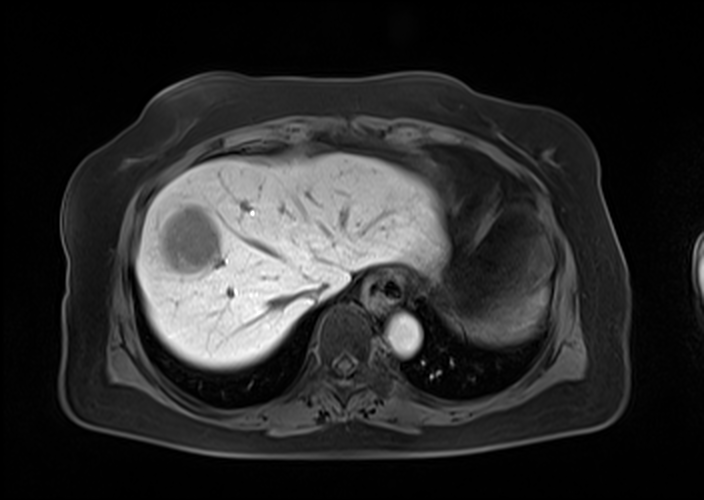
Preoperative liver MRI, hepatobiliary phase (gadoxetate), transverse slice.
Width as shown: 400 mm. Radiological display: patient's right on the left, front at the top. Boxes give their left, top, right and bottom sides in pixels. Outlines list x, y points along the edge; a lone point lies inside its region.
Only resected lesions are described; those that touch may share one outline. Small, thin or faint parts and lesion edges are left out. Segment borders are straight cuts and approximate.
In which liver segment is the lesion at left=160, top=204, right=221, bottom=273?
S8.
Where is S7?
Outline (298, 296) (309, 302) (307, 309) (277, 343) (251, 361) (225, 367) (202, 365) (186, 359) (164, 341).
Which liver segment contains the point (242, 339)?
S7.
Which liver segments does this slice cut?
S1, S2, S4, S7 and S8.